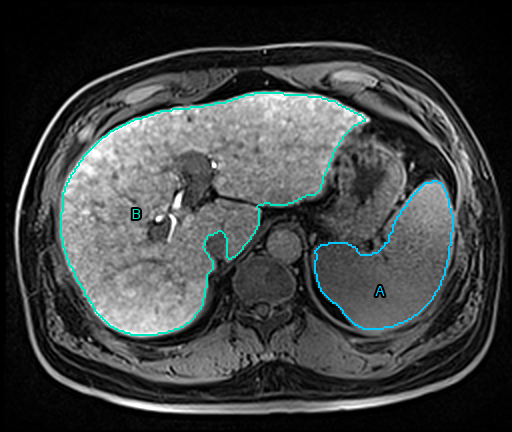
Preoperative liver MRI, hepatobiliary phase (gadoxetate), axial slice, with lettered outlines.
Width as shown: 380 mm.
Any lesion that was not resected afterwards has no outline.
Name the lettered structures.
A: spleen
B: liver